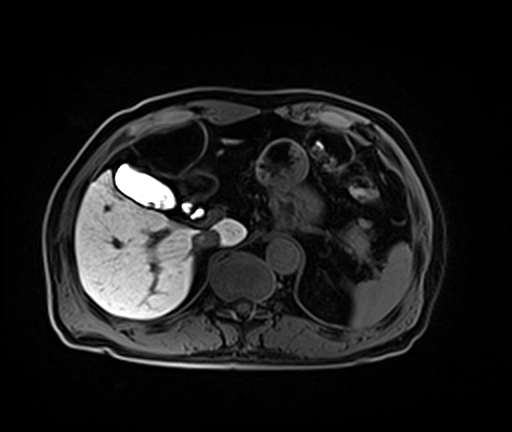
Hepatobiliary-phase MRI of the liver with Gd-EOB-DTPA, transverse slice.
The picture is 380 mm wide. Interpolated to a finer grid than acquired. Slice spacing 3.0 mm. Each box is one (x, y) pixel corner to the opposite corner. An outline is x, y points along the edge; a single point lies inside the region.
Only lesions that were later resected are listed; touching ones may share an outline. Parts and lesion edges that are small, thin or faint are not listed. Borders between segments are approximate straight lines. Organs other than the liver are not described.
{"segment I": "outline 224,218 231,218 243,224 245,237 239,243 235,245 222,245 220,243 220,236 214,226", "segment V": "outline 104,172 111,174 111,187 120,198 140,208 159,212 176,226 193,230 191,243 158,245 168,233 167,229 160,229 149,236 149,243 76,247 76,220 82,200 90,184", "segment VI": "outline 110,244 191,244 191,277 185,297 169,311 145,319 116,315 104,309 92,299 82,285 76,248"}